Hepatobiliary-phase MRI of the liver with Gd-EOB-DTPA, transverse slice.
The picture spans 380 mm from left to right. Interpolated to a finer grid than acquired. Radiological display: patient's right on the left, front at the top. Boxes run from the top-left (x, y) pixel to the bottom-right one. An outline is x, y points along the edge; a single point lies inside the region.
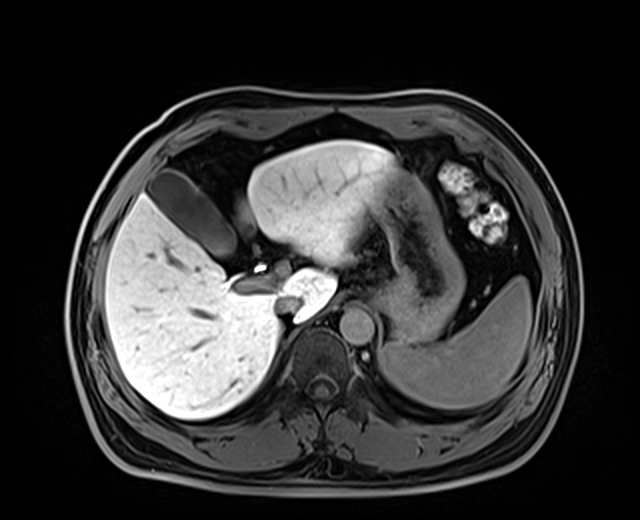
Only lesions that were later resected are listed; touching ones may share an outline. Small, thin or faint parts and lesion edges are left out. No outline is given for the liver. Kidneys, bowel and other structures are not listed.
The spleen occupies outline 518,280 527,300 525,347 509,377 491,395 471,403 434,403 392,381 392,376 384,369 386,344 403,346 410,352 437,352 465,334.